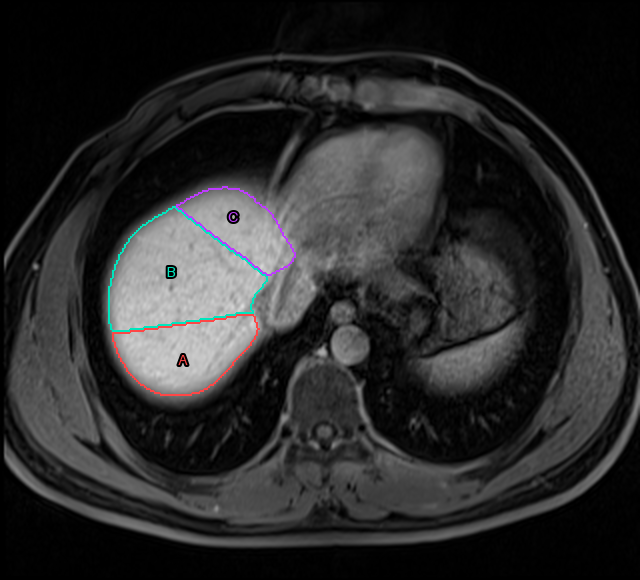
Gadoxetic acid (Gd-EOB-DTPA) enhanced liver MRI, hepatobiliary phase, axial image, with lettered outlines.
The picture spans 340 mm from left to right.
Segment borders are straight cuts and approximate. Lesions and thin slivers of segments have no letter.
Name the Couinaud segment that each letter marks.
A: segment 7
B: segment 8
C: segment 4